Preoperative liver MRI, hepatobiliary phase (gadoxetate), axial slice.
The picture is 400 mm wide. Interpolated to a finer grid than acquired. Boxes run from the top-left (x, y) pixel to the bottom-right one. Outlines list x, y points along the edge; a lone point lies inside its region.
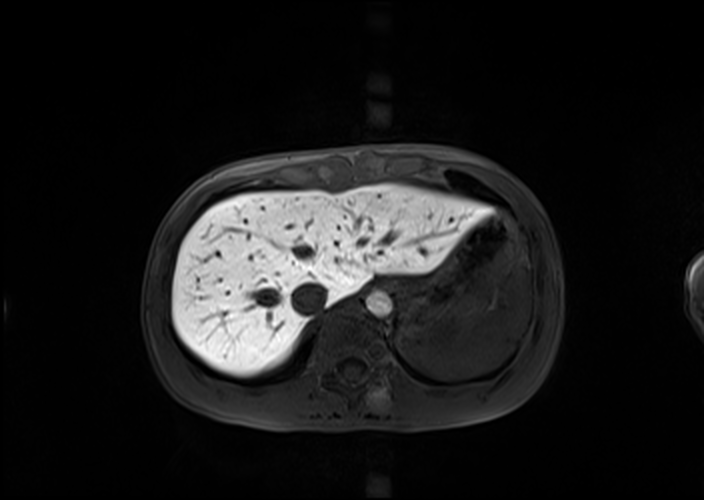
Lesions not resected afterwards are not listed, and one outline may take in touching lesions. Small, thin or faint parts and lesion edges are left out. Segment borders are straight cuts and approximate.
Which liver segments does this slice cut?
Segments 1, 2, 4, 7 and 8.
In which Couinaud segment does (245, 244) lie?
Segment 8.
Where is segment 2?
Outline 382,184 411,186 479,200 493,208 493,215 476,225 433,269 425,273 374,275 365,267 348,263 348,200 352,190.
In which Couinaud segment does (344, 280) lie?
Segment 1.
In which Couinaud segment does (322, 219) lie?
Segment 4.